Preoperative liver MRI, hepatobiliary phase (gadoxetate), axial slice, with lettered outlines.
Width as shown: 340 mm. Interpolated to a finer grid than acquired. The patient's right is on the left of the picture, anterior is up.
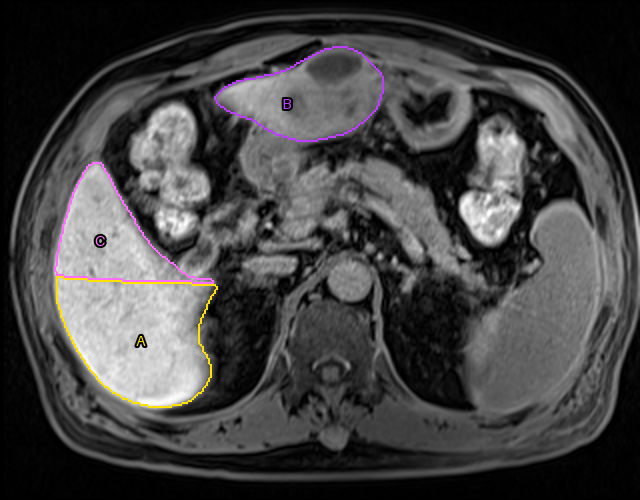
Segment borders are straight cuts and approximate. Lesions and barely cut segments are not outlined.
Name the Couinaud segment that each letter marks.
A: segment VI (right posterior section, inferior)
B: segment III (left lateral section, inferior)
C: segment V (right anterior section, inferior)